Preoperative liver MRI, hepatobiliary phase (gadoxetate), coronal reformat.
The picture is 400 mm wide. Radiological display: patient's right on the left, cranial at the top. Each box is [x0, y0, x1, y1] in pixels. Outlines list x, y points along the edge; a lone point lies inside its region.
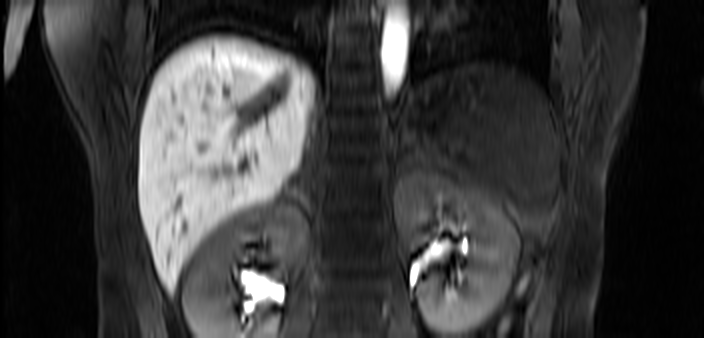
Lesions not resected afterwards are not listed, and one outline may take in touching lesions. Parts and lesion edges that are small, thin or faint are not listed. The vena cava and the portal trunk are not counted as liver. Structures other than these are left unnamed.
{"liver": "[138, 32, 315, 295]", "spleen": "[474, 79, 555, 205]"}
No resected lesion lies on this slice.